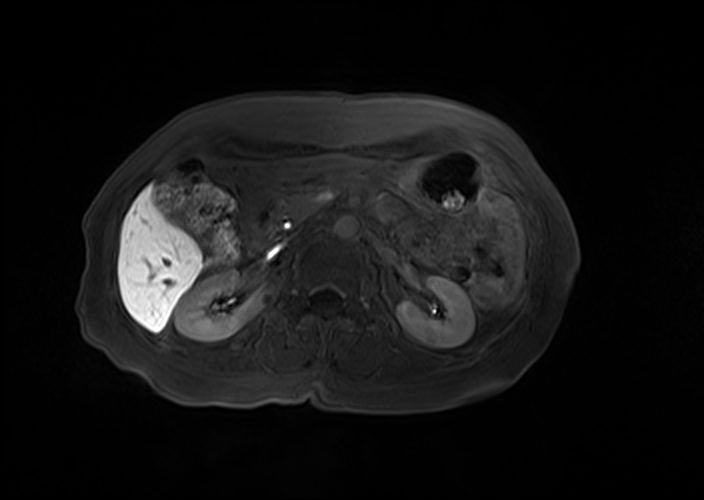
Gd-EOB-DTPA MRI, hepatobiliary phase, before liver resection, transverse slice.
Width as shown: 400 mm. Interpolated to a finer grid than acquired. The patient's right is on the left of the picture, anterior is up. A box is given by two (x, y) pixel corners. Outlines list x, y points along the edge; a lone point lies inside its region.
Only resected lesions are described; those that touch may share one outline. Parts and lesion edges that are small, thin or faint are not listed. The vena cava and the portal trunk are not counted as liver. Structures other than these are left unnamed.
The liver lies at (118, 184)-(203, 333). The right paraspinal musculature lies at (272, 351). The left paraspinal musculature lies at (369, 354).